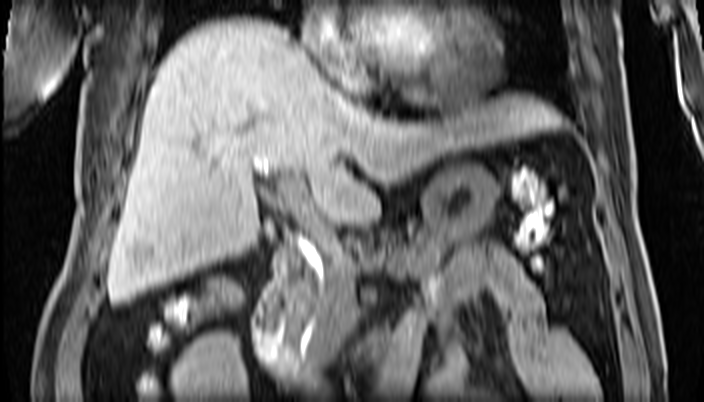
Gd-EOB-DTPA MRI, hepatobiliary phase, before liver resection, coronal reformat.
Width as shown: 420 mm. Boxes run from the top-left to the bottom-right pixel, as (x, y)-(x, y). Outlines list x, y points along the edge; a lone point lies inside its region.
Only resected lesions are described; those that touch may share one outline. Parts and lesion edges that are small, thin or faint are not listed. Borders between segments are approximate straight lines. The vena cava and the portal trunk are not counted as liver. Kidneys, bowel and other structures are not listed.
On this slice:
- Liver: outline (231, 20) (274, 25) (323, 89) (369, 116) (373, 126) (474, 126) (476, 116) (496, 111) (509, 95) (532, 95) (561, 119) (554, 130) (496, 145) (451, 145) (396, 180) (377, 180) (347, 160) (351, 179) (379, 202) (378, 220) (329, 225) (312, 199) (306, 165) (249, 175) (257, 202) (252, 245) (111, 306) (110, 252) (158, 71) (195, 30)